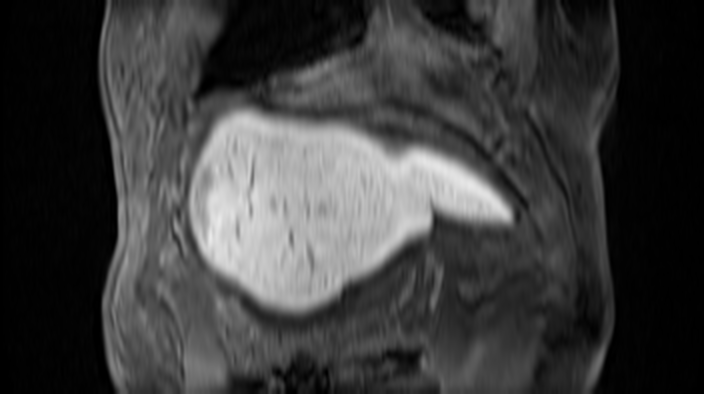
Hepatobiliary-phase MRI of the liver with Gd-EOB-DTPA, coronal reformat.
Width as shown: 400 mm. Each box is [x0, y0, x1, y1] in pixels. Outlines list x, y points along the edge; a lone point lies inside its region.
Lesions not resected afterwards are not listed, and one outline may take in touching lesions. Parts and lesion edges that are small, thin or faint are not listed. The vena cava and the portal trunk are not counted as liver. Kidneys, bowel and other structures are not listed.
Liver: outline 229,111 348,123 376,135 387,154 440,148 447,160 472,160 465,170 493,180 513,210 513,226 459,227 435,214 429,238 405,245 370,282 347,282 316,313 285,319 274,307 259,307 220,270 206,269 184,207 194,161 202,158 198,149 206,146 202,136.
No resected lesion lies on this slice.